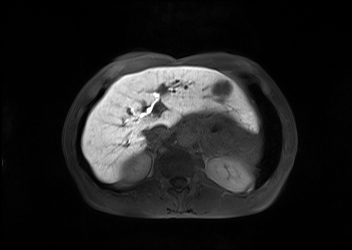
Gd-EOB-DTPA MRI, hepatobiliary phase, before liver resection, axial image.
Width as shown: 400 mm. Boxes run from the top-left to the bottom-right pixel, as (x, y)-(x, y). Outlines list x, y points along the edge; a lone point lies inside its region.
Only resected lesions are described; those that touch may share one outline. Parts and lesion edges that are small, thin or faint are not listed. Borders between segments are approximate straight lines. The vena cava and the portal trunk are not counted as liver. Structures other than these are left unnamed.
On this slice:
- Liver: outline (160, 66) (206, 67) (228, 77) (242, 89) (251, 105) (258, 131) (243, 127) (232, 115) (220, 110) (203, 109) (181, 113) (181, 118) (170, 127) (157, 123) (146, 129) (144, 146) (121, 162) (116, 180) (107, 182) (100, 179) (82, 148) (82, 137) (90, 111) (110, 86) (123, 76)
- Spleen: (228, 137)-(262, 164)
- Right paraspinal musculature: (147, 201)
- Left paraspinal musculature: (210, 201)
- Focal liver lesion: (211, 79)-(232, 97); in S3; measuring 26 mm on this slice; darker than the surrounding parenchyma